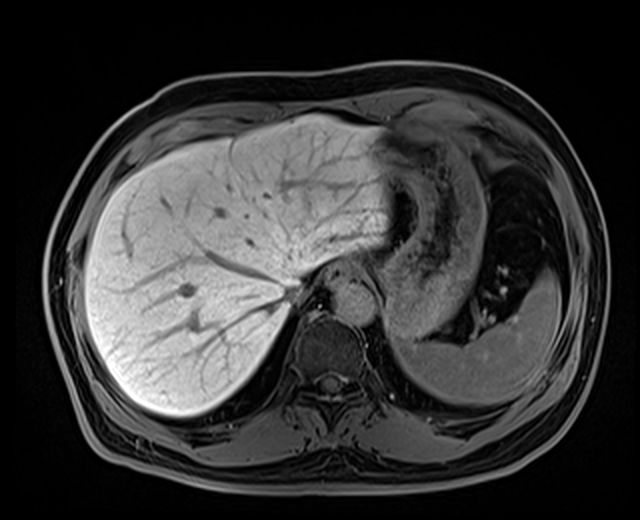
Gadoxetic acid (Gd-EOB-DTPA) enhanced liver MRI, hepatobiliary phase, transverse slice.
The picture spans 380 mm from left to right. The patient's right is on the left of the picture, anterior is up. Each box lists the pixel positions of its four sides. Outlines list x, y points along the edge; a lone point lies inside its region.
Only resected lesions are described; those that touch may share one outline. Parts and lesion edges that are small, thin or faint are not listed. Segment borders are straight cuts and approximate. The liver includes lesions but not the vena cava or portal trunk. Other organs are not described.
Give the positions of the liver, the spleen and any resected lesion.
The liver lies at outline (308, 114) (379, 130) (373, 155) (381, 166) (379, 183) (385, 198) (381, 243) (365, 251) (334, 255) (298, 275) (299, 285) (286, 283) (279, 298) (287, 304) (281, 327) (255, 369) (219, 403) (191, 415) (168, 415) (138, 403) (108, 369) (86, 311) (86, 264) (106, 204) (128, 178) (170, 152) (208, 140) (237, 140) (248, 132). The spleen lies at outline (544, 270) (559, 282) (555, 335) (537, 365) (495, 399) (466, 401) (436, 395) (408, 371) (390, 345) (388, 336) (393, 334) (410, 346) (439, 342) (465, 350) (522, 309).
No lesion that was later resected is cut by this slice.